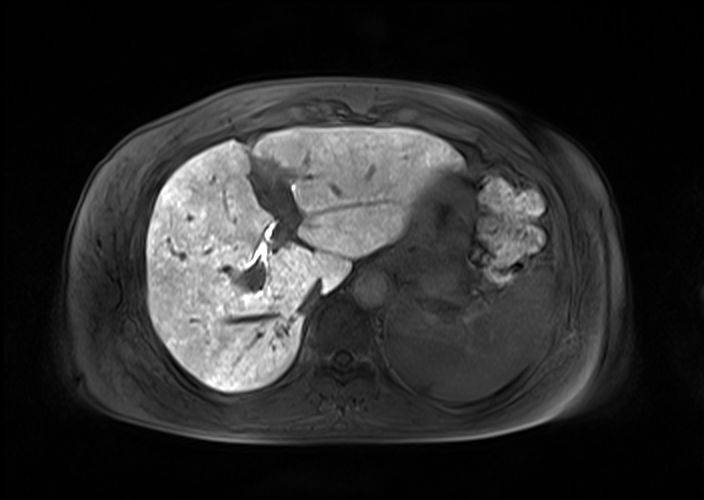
Hepatobiliary-phase MRI of the liver with Gd-EOB-DTPA, axial image.
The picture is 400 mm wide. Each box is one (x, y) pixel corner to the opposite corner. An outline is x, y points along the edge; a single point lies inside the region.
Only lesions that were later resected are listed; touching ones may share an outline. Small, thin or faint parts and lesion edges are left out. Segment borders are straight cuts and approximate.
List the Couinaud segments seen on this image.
Segments 1, 2, 4, 7 and 8.
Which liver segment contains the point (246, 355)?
Segment 7.
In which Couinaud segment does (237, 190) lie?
Segment 4.